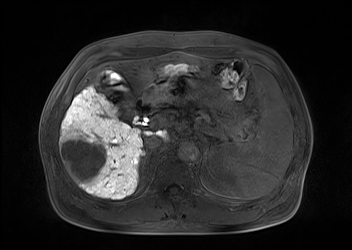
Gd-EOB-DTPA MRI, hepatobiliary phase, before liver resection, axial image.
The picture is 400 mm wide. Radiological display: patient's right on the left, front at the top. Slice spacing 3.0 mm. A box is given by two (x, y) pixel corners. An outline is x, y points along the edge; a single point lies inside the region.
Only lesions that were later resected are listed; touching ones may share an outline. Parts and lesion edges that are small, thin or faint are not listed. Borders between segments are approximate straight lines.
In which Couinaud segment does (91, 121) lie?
Segment V (right anterior section, inferior).
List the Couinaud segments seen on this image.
Segments III, V and VI.
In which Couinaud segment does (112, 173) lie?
Segment VI (right posterior section, inferior).
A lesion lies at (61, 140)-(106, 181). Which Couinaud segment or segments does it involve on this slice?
Segment VI, partly also segment V.